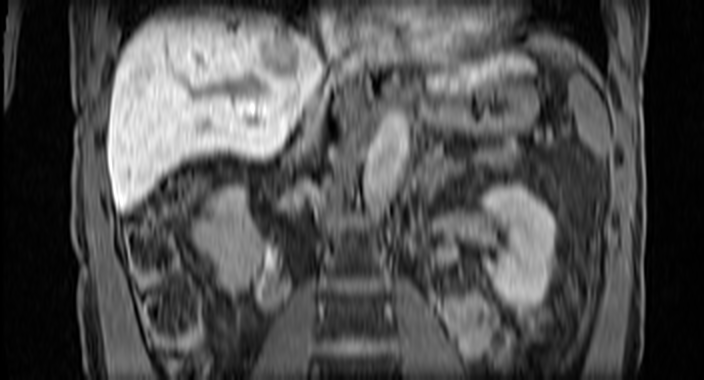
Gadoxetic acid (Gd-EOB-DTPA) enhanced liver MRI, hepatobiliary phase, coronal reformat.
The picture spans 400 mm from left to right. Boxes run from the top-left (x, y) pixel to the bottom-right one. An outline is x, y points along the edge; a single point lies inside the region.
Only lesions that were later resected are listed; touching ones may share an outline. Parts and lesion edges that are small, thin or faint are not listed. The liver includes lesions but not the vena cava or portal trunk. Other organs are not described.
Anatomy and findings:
- Liver: (106, 5) to (321, 210) and (428, 53) to (535, 94)
- Spleen: (570, 79) to (607, 147)
- Hepatic lesion: (260, 37) to (299, 78); measuring 26 mm on this slice; hypointense to the surrounding liver